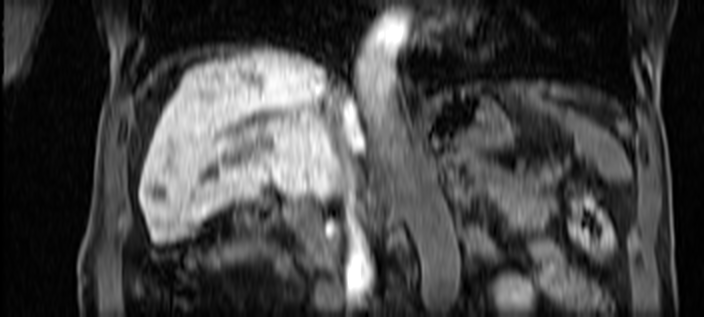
Gadoxetic acid (Gd-EOB-DTPA) enhanced liver MRI, hepatobiliary phase, coronal reformatted image.
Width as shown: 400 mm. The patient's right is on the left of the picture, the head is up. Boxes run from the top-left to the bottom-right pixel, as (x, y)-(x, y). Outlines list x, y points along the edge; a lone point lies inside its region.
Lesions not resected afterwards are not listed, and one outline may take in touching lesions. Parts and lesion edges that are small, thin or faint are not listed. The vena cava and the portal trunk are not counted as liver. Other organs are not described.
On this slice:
- Liver: (140, 48)-(339, 242) and (340, 100)-(365, 152)
- Spleen: outline (577, 116) (580, 116) (583, 122) (595, 122) (597, 127) (602, 127) (607, 135) (613, 138) (615, 146) (621, 149) (623, 167) (629, 170) (622, 179) (607, 179) (588, 154) (580, 151) (580, 144) (574, 141) (572, 130) (572, 122)
No lesion that was later resected is cut by this slice.